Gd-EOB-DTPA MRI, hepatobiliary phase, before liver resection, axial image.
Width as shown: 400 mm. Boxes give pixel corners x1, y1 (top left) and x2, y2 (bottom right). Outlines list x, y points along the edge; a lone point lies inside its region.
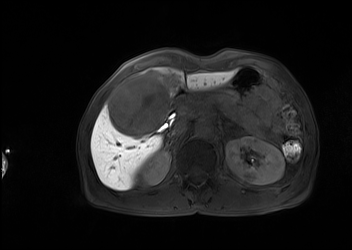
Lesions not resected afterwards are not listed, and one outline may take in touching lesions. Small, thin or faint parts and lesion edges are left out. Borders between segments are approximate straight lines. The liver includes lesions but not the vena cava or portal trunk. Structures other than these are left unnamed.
{"liver": "x1=91 y1=67 x2=184 y2=189 and x1=187 y1=71 x2=235 y2=89", "right paraspinal muscle group": "(166, 198)", "left paraspinal muscle group": "(227, 197)", "focal liver lesion": "x1=108 y1=69 x2=180 y2=139; lying in segment V, partly also segment IV; 95 mm across on this slice; hypointense to the surrounding liver"}